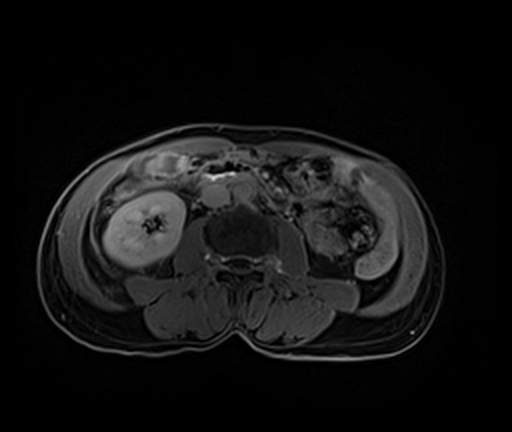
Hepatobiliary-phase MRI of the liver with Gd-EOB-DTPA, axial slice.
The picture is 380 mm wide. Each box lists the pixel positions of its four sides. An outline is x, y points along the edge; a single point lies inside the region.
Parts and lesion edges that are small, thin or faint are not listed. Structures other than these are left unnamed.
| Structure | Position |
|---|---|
| right paraspinal musculature | left=144, top=286, right=227, bottom=339 |
| left paraspinal musculature | left=246, top=286, right=335, bottom=345 |